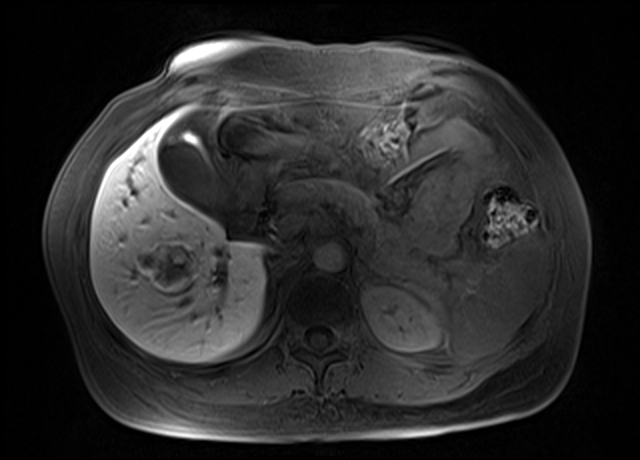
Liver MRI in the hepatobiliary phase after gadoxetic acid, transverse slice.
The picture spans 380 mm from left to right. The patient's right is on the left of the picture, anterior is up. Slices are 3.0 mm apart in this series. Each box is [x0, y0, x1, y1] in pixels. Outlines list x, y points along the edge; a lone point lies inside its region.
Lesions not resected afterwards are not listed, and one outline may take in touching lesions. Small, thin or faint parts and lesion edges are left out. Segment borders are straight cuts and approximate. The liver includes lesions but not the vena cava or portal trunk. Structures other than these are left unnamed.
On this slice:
- Liver: [90, 114, 263, 361]
- Spleen: outline 526,238 537,238 545,246 539,289 535,290 529,307 513,322 511,329 483,353 469,357 458,355 450,345 450,318 454,317 466,296 480,289 484,278 498,265 500,256
- Lesion: [138, 242, 195, 291]; lying in Couinaud segments V and VI; measuring 36 mm on this slice